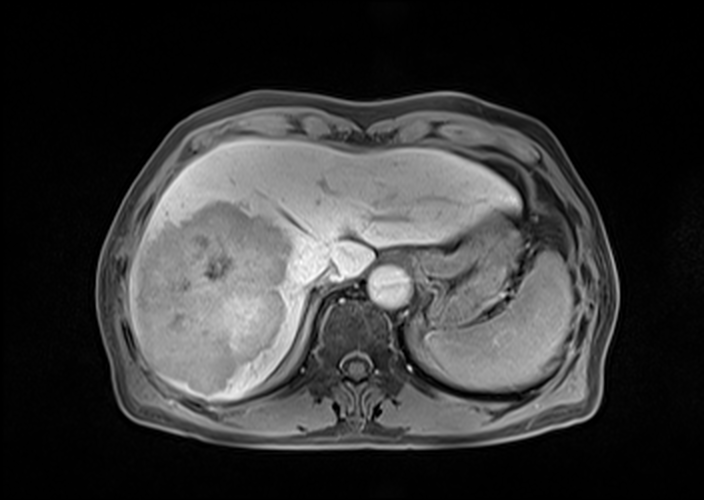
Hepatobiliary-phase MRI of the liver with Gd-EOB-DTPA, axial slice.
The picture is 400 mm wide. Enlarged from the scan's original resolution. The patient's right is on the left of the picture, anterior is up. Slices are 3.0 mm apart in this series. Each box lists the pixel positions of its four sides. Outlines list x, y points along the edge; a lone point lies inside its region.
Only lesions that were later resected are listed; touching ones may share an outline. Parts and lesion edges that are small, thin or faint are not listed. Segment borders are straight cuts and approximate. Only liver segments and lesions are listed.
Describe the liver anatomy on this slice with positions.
Segment 1: outline (342, 238) (359, 240) (375, 252) (373, 263) (355, 277) (340, 277) (338, 268) (326, 257) (328, 246). Segment 2 occupies outline (398, 148) (439, 150) (477, 164) (515, 190) (521, 205) (492, 207) (471, 225) (443, 241) (370, 247) (352, 235) (358, 154). Segment 4 lies at outline (238, 140) (293, 140) (357, 154) (351, 235) (326, 247) (214, 153) (216, 148). Segment 7 occupies outline (306, 282) (299, 321) (287, 351) (265, 379) (239, 397) (202, 397) (170, 383) (150, 365) (134, 329). Segment 8: outline (210, 152) (319, 240) (327, 248) (327, 265) (305, 283) (134, 327) (130, 291) (134, 266) (154, 212) (170, 184) (192, 162). The lesion lies at outline (214, 200) (229, 200) (250, 214) (271, 218) (287, 232) (291, 251) (279, 284) (285, 317) (273, 343) (227, 389) (202, 393) (162, 375) (148, 359) (138, 335) (132, 282) (134, 266) (154, 234) (191, 220), located in segments 7 and 8, measuring 111 mm on this slice.